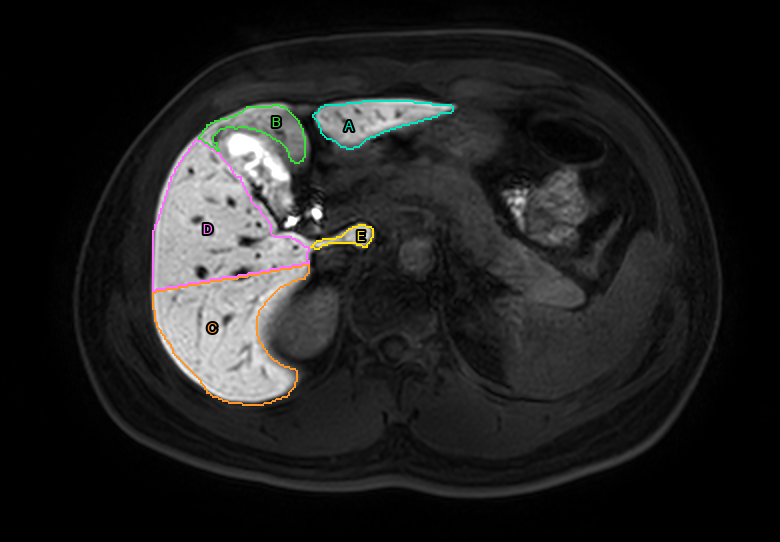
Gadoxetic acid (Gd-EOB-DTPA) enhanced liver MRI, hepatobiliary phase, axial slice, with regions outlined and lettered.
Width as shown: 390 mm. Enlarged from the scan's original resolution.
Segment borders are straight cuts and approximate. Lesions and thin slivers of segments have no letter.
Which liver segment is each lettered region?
A: segment 3
B: segment 4
C: segment 6
D: segment 5
E: segment 1